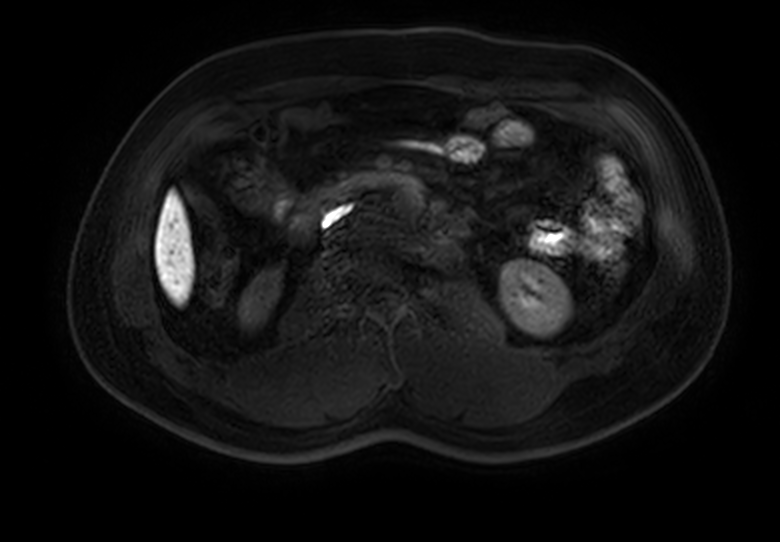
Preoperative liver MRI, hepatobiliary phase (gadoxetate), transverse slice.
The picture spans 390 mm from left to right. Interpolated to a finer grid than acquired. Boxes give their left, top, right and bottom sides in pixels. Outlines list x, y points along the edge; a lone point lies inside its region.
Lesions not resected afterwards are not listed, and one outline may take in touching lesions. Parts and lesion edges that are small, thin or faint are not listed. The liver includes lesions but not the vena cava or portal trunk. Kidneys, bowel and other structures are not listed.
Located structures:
- Liver: left=154, top=186, right=195, bottom=307
- Right paraspinal musculature: left=228, top=326, right=391, bottom=421
- Left paraspinal musculature: left=396, top=320, right=555, bottom=423
No resected lesion lies on this slice.